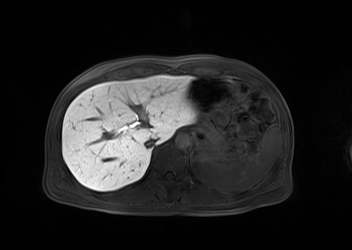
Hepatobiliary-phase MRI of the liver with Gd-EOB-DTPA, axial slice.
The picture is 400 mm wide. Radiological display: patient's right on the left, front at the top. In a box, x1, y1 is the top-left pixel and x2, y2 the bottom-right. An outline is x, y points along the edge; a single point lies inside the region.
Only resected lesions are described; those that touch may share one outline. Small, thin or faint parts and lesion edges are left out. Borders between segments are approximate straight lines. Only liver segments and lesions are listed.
S1 occupies outline 153,125 170,126 174,129 174,133 161,143 156,145 156,142 160,139 159,137 149,137 147,140 145,140 140,132 141,128 149,129 153,127. S3 occupies outline 157,75 195,77 185,89 185,97 195,114 193,123 181,125 176,130 172,126 166,124 150,125 148,123 140,80. S4 is seen at outline 127,79 139,80 140,83 141,95 147,119 147,122 141,123 141,127 139,129 140,134 116,118 77,97 89,87 96,84. S7 lies at outline 149,149 150,150 149,163 143,176 135,182 127,183 108,190 96,190 86,186 77,179 67,164. S8: outline 76,97 141,135 144,139 144,147 148,148 148,149 67,163 62,154 61,147 62,125 65,112 69,104.
No lesion that was later resected is cut by this slice.